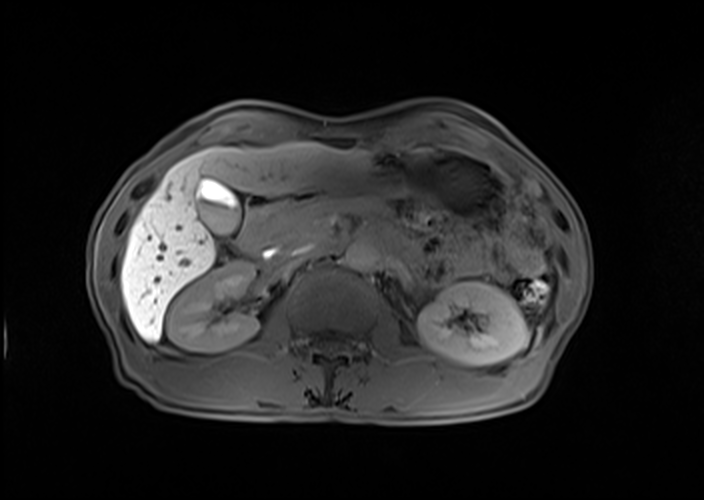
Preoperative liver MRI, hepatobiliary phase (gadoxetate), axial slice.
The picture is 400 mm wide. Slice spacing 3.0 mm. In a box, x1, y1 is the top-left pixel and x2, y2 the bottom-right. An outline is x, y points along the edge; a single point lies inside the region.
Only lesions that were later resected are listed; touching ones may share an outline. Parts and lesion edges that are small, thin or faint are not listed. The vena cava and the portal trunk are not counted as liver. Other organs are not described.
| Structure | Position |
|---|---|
| liver | outline 294,140 313,140 328,148 351,150 367,162 367,167 279,193 236,189 217,175 198,173 193,188 195,219 213,238 215,255 209,269 171,296 163,312 161,337 157,341 144,341 124,305 120,268 132,226 168,168 188,154 195,156 196,152 206,148 253,150 |
| right paraspinal muscle group (erector spinae) | outline 274,356 287,356 293,360 294,368 319,366 323,391 314,393 306,389 301,407 286,407 281,401 226,405 194,399 174,387 164,375 164,362 168,360 263,360 |
| left paraspinal muscle group (erector spinae) | outline 372,362 437,362 487,370 503,380 503,387 495,395 482,399 481,403 451,409 414,411 352,407 348,405 348,396 336,391 334,376 352,364 367,366 |
No lesion that was later resected is cut by this slice.